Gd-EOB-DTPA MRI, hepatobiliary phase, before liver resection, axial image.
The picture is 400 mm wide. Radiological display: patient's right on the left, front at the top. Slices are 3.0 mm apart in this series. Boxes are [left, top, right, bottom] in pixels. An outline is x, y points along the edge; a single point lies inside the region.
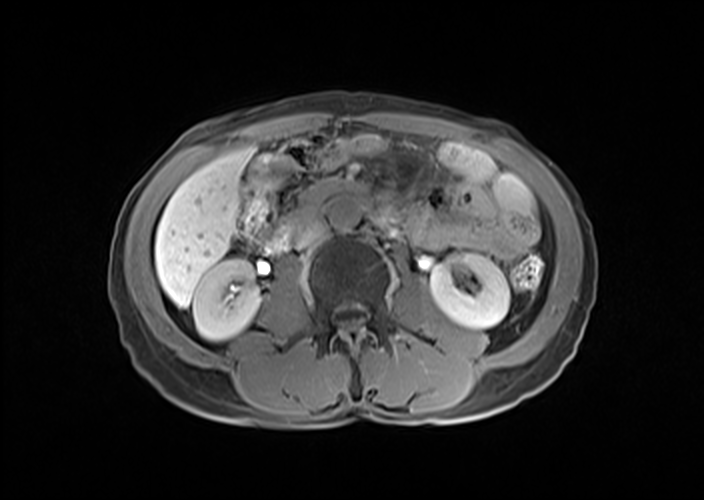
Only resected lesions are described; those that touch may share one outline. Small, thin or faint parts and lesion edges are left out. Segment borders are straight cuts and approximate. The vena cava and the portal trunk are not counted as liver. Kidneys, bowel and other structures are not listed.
Liver: outline 248,148 255,148 255,151 241,170 239,203 229,232 229,249 209,264 195,284 189,307 180,307 168,297 156,269 158,224 176,190 186,180 204,166 236,150. The right paraspinal musculature lies at outline 302,344 309,346 318,358 335,354 345,362 345,391 338,393 333,403 307,411 270,409 250,401 238,389 236,368 242,362 258,356 281,354. The left paraspinal musculature lies at outline 406,338 471,366 475,374 471,389 455,401 429,407 412,407 420,395 417,391 405,405 376,401 362,379 364,358 374,348 389,352.